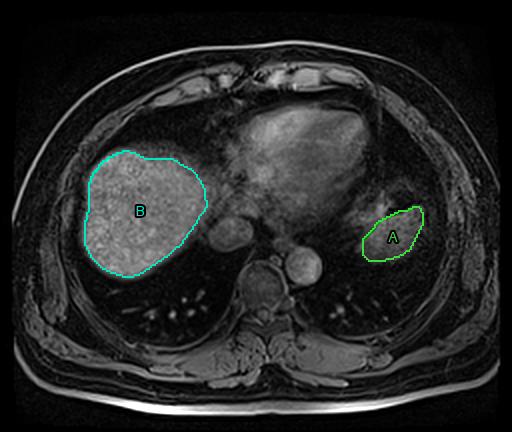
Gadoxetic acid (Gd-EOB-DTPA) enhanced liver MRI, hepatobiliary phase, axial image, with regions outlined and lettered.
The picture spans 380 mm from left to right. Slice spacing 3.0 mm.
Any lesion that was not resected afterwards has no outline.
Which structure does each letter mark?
A: spleen
B: liver